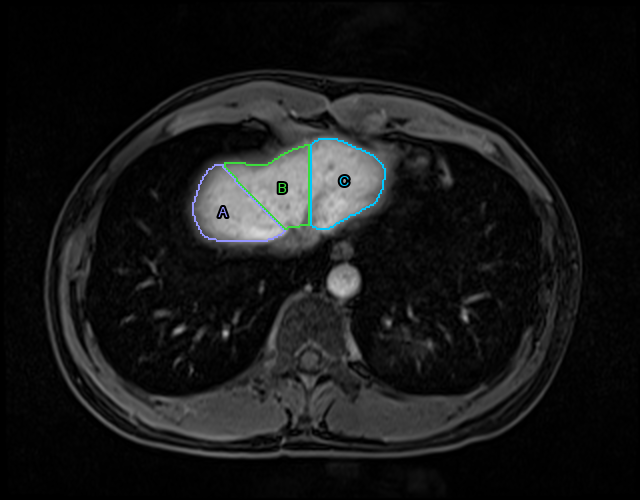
Preoperative liver MRI, hepatobiliary phase (gadoxetate), transverse slice, with lettered outlines.
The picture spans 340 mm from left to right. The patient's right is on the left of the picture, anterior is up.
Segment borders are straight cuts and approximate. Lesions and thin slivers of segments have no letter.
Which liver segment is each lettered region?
A: Couinaud segment VIII
B: Couinaud segment IV
C: Couinaud segment II